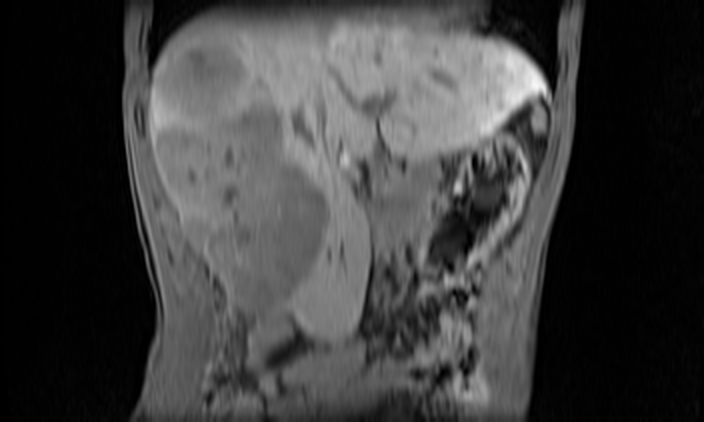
Hepatobiliary-phase MRI of the liver with Gd-EOB-DTPA, coronal reconstruction from the axial series.
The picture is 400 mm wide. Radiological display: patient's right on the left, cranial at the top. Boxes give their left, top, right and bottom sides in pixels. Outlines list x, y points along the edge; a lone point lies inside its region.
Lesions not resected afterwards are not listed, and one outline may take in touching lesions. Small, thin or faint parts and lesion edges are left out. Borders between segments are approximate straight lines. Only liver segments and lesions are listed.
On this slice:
- S2: left=366, top=37, right=547, bottom=110
- S3: left=380, top=110, right=521, bottom=163
- S4: outline (304, 11) (385, 33) (365, 48) (369, 98) (355, 112) (373, 122) (371, 156) (361, 163) (341, 147) (327, 164) (369, 222) (367, 288) (346, 347) (315, 342) (294, 310) (300, 154) (314, 146) (308, 85) (298, 77)
- S5: outline (226, 127) (295, 127) (303, 143) (299, 156) (303, 159) (305, 199) (299, 212) (293, 310) (277, 310) (275, 315) (235, 310) (220, 275) (212, 272) (218, 251) (214, 228) (226, 220) (228, 209) (226, 164) (232, 154)
- S6: outline (149, 126) (225, 127) (231, 154) (225, 164) (227, 209) (225, 220) (213, 228) (217, 251) (213, 254) (212, 268) (207, 268) (192, 251) (192, 244) (186, 241) (178, 225) (180, 212) (160, 188)
- S7: left=148, top=16, right=223, bottom=126
- S8: outline (245, 5) (280, 5) (283, 11) (303, 11) (297, 77) (307, 85) (307, 104) (311, 106) (306, 126) (218, 125) (220, 106) (210, 98) (210, 85) (216, 83) (214, 54) (224, 40) (226, 11) (242, 11)
- Focal liver lesion: left=154, top=32, right=333, bottom=315; in S5, S6 and S7; longest diameter 165 mm here